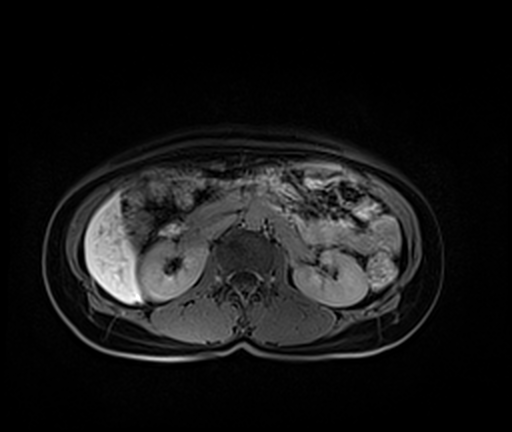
Liver MRI in the hepatobiliary phase after gadoxetic acid, transverse slice.
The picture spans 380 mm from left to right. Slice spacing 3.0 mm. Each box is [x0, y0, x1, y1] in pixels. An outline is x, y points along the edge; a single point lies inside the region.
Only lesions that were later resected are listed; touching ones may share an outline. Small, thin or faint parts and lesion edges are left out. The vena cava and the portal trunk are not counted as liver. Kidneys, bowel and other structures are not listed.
The liver occupies outline 114,196 119,198 119,213 125,241 135,254 133,273 139,290 139,301 133,303 126,303 104,289 90,273 86,263 88,226 94,214. The right paraspinal muscle group is seen at outline 200,298 211,298 216,304 227,302 237,310 235,327 229,337 216,339 213,343 182,341 170,337 152,323 150,316 156,308 185,306. The left paraspinal muscle group occupies outline 274,298 291,300 306,308 333,310 337,321 329,333 305,343 258,337 250,327 248,310 254,304 267,306.
No resected lesion lies on this slice.